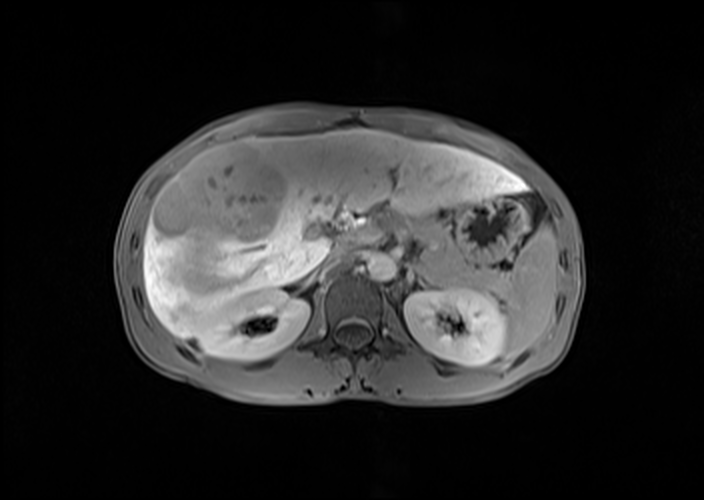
Gd-EOB-DTPA MRI, hepatobiliary phase, before liver resection, axial image.
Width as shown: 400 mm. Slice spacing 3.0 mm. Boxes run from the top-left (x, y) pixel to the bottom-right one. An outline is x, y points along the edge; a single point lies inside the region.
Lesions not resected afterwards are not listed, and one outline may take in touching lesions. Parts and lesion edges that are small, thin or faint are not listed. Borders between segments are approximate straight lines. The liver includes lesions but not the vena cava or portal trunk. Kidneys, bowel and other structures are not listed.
Findings:
- Liver: outline 370,126 493,158 521,176 529,189 419,215 394,207 383,191 363,213 345,203 331,217 316,217 306,209 305,241 325,236 331,247 303,279 234,301 187,337 160,321 146,293 144,236 166,182 192,158 226,142
- Spleen: (512, 230) to (555, 339)
- Right paraspinal musculature: (295, 378)
- Left paraspinal musculature: (358, 356) to (495, 397)
- Liver lesion: (152, 140) to (291, 307); lying in segment VI with extension into segment V; measuring 98 mm on this slice